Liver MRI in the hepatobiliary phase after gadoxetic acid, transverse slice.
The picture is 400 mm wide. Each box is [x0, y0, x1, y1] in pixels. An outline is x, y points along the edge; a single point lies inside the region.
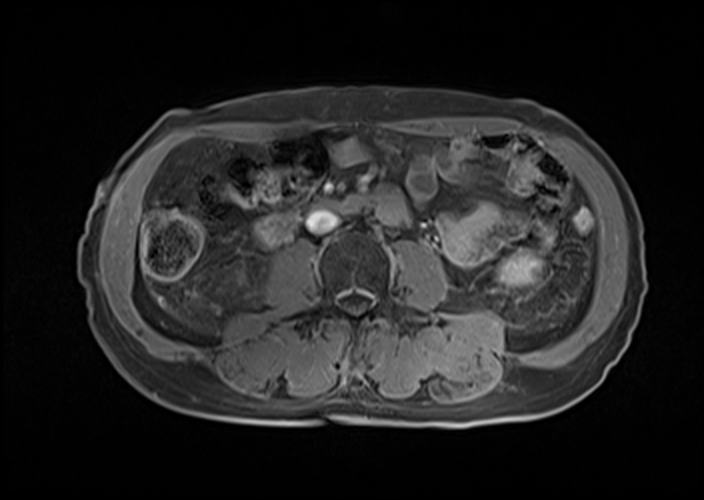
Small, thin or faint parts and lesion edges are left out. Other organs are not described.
{"right paraspinal muscle group": "[222, 330, 345, 397]", "left paraspinal muscle group": "[366, 330, 497, 403]"}